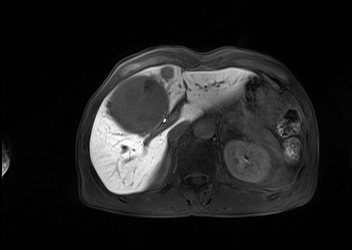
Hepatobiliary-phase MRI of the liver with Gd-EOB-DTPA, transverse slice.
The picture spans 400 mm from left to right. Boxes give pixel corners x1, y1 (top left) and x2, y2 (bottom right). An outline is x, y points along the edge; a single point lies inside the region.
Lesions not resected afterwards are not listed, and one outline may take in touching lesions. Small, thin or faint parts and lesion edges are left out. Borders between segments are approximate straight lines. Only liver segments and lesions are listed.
Segment 1 is seen at outline 185,103 187,103 187,104 189,106 190,106 192,108 193,108 196,111 197,111 198,112 198,115 192,120 183,120 182,121 179,121 179,117 180,116 180,109. Segment 3 lies at outline 229,67 252,71 253,74 249,74 239,89 226,99 205,108 200,112 192,107 190,105 191,72 216,71. Segment 4 is seen at outline 165,64 180,67 182,75 185,72 190,72 189,105 187,97 188,86 183,77 184,92 174,103 168,113 129,79 144,69. Segment 5 lies at outline 127,79 168,114 161,123 161,132 166,131 166,136 91,160 90,138 95,118 106,97. Segment 6 lies at outline 166,137 166,144 162,156 147,185 141,190 127,193 118,193 110,190 102,181 92,162 93,160. The hepatic lesion occupies outline 164,66 172,67 174,75 164,83 165,88 168,90 169,110 157,129 148,131 146,135 140,135 120,127 107,107 112,91 132,77 148,74 158,75, lying in segment 5, partly also segment 4, longest diameter 90 mm here, hypointense relative to the liver.